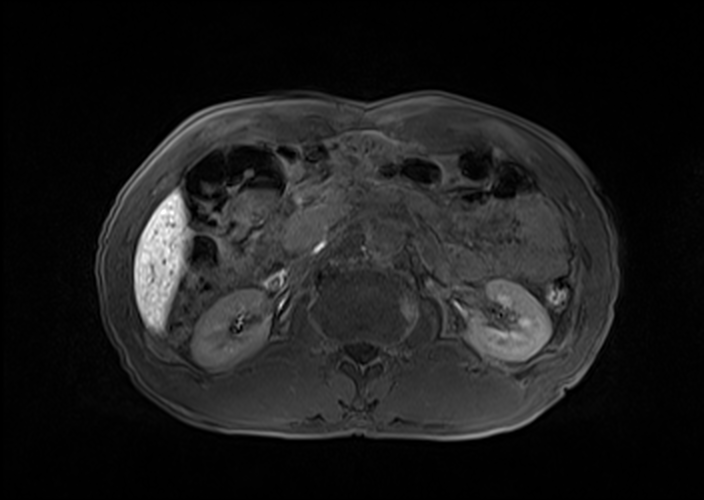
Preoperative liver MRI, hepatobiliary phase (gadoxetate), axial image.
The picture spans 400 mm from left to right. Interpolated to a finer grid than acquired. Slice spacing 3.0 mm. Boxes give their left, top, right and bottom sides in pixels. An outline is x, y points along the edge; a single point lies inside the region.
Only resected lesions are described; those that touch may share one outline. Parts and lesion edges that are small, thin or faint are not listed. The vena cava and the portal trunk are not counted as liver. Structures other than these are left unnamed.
The liver lies at outline (174, 188) (179, 188) (189, 218) (189, 249) (165, 333) (154, 335) (140, 321) (136, 309) (134, 256) (138, 238) (152, 212). The right paraspinal muscle group (erector spinae) occupies outline (310, 354) (319, 356) (322, 380) (343, 374) (351, 382) (351, 395) (341, 406) (341, 417) (333, 423) (321, 413) (275, 423) (230, 419) (208, 411) (200, 401) (208, 384) (248, 366) (288, 358) (305, 360). The left paraspinal muscle group (erector spinae) is seen at outline (400, 366) (437, 366) (450, 370) (456, 366) (469, 366) (472, 370) (489, 370) (509, 382) (515, 401) (503, 415) (475, 425) (432, 425) (403, 417) (387, 421) (370, 419) (378, 402) (364, 399) (364, 386) (380, 378) (391, 384).
This slice passes through no resected lesion.